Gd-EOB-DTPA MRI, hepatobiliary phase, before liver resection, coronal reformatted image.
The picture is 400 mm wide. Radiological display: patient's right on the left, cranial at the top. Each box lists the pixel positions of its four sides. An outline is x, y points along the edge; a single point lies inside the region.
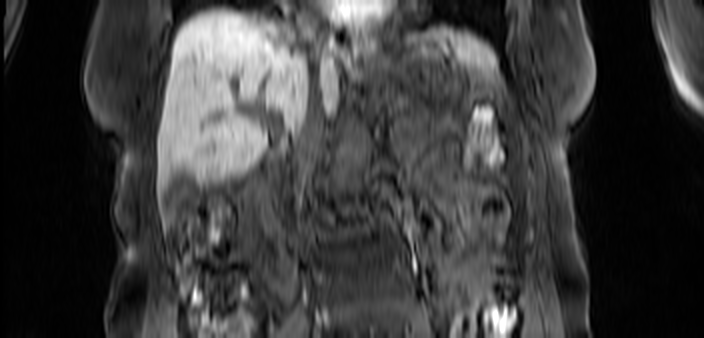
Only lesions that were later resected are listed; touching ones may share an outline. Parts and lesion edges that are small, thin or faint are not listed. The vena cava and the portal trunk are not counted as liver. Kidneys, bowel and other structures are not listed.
{"liver": "left=156, top=11, right=307, bottom=236 and left=320, top=58, right=339, bottom=110", "focal liver lesion": "left=162, top=164, right=203, bottom=210; measuring 30 mm on this slice; darker than the surrounding parenchyma"}